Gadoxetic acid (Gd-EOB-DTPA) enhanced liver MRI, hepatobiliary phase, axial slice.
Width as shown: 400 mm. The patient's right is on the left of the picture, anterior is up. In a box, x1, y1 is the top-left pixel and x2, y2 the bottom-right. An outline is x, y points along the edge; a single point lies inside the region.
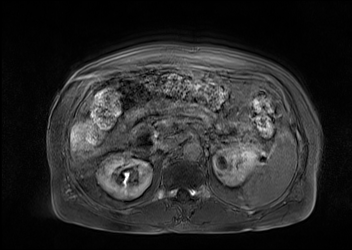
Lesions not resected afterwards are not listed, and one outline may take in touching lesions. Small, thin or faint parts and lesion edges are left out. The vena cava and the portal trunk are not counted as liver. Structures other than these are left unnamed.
Anatomy and findings:
- Liver: (79, 138)
- Spleen: outline 282,134 287,134 289,143 292,146 293,156 295,157 295,163 289,174 287,184 270,198 252,201 248,195 248,187 264,167 268,165 280,144
- Right back muscle group (paraspinal): (154, 213)
- Left back muscle group (paraspinal): (212, 211)